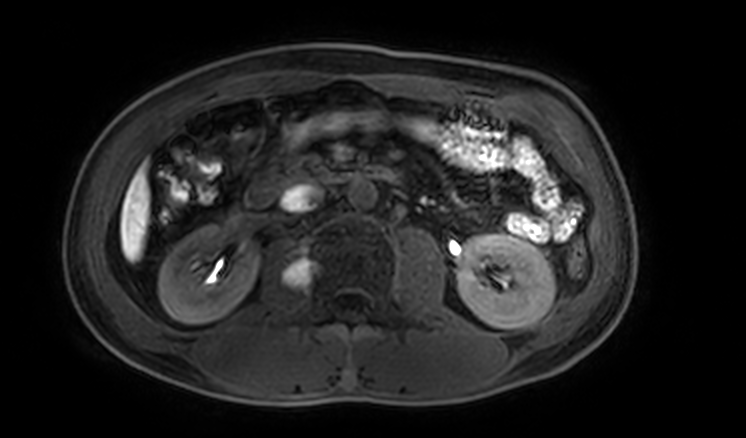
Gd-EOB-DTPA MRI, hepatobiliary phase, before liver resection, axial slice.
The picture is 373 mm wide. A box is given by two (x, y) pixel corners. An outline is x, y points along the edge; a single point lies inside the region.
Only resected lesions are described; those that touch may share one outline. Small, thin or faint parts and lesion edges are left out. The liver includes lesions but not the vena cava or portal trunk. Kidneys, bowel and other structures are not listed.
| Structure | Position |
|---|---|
| liver | (122, 158)-(149, 263) |
| right back muscle group (paraspinal) | (192, 326)-(343, 393) |
| left back muscle group (paraspinal) | (356, 330)-(507, 395) |
No resected lesion lies on this slice.